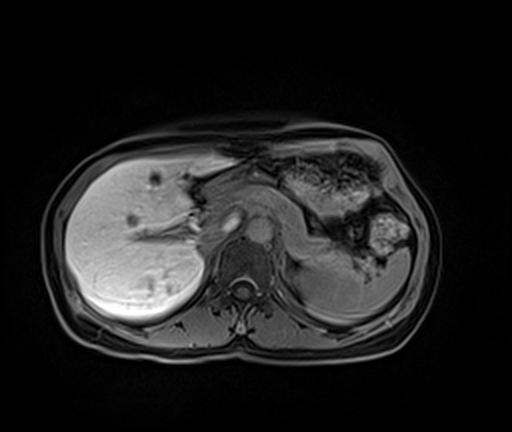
Hepatobiliary-phase MRI of the liver with Gd-EOB-DTPA, axial image.
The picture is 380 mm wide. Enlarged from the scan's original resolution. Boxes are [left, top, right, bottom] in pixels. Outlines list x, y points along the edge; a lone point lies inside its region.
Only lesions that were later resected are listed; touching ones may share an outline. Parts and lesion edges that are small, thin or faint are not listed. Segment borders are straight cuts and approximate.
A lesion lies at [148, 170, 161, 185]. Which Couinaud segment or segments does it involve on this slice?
S4.
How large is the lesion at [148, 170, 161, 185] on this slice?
About 13 mm.
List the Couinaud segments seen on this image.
S3, S4, S5 and S6.
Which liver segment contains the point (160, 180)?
S4.
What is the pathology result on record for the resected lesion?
Hepatic angiomyolipoma.